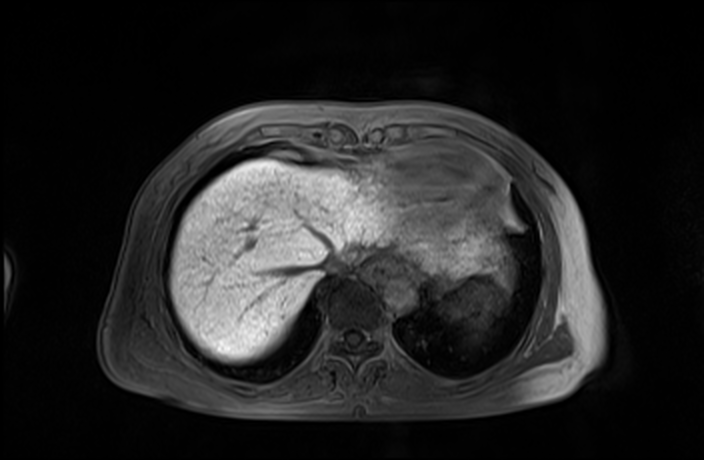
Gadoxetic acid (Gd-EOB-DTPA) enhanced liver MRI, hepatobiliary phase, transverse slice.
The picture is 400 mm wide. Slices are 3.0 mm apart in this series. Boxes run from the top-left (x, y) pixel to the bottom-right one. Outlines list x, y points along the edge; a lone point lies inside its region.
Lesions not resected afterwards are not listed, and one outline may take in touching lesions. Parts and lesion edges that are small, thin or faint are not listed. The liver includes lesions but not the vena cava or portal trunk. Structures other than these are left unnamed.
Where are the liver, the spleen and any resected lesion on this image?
The liver occupies outline 254,158 339,168 358,184 367,184 387,196 401,223 397,233 385,241 344,243 349,253 336,253 336,246 328,245 313,266 323,277 309,288 277,341 253,355 220,357 194,341 178,313 172,258 194,198 222,172. Spleen: outline 466,282 477,282 497,292 499,309 489,316 491,323 485,329 472,327 461,317 452,317 440,307 455,298.